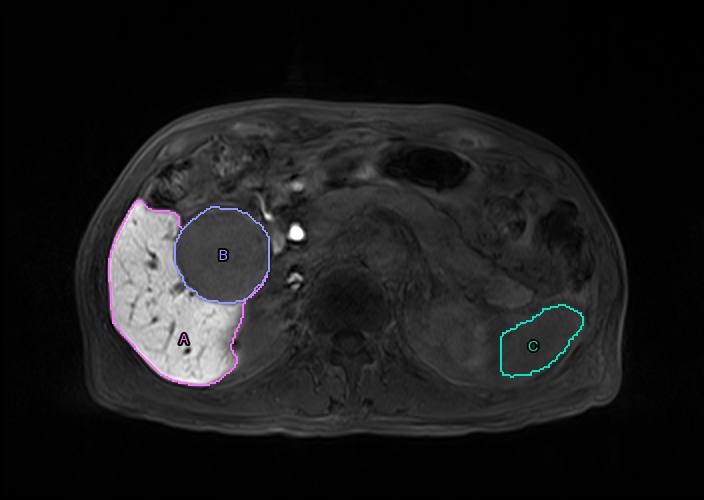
Liver MRI in the hepatobiliary phase after gadoxetic acid, transverse slice, with regions outlined and lettered.
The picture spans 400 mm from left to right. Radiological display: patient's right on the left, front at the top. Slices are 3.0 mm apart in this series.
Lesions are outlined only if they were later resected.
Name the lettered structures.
A: liver
B: hepatic lesion (later resected)
C: spleen